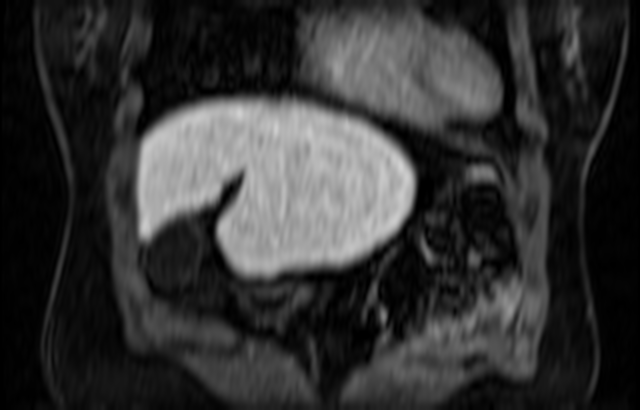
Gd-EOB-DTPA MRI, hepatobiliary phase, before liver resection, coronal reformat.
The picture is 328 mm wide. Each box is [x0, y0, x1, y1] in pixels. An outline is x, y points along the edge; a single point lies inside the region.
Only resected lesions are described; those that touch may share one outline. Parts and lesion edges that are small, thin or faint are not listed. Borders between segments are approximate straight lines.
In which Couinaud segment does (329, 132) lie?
Segment II (left lateral section, superior).
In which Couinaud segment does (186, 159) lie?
Segment IV (left medial section).
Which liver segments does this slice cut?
Segments II, III and IV.